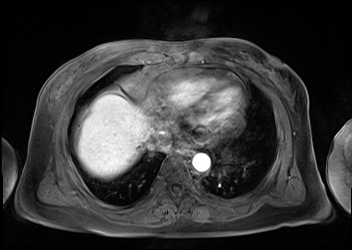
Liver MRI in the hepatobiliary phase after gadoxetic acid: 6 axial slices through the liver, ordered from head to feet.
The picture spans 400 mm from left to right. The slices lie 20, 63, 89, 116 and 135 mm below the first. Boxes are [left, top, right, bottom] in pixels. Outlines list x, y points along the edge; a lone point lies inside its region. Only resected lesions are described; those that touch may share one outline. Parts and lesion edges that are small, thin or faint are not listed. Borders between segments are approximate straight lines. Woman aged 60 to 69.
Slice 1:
Seen here: segments 4, 7 and 8.
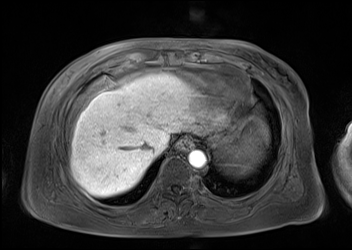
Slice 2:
Seen here: segments 1, 2, 4, 7 and 8.
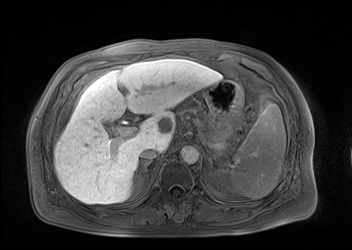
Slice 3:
Seen here: segments 1, 3, 4, 5 and 6. Hepatic lesion at [157, 116, 173, 134], in segment 1, measuring 22 mm on this slice, hypointense to the surrounding liver.
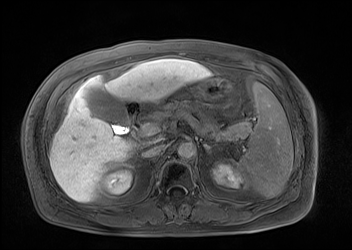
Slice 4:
Seen here: segments 3, 4, 5 and 6.
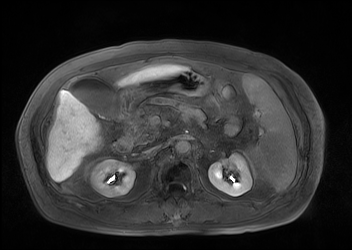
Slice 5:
Seen here: segments 3, 5 and 6.
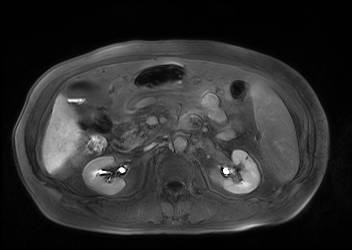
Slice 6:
Seen here: the liver.
Overall: hepatic lesion in segment 1, up to 22 mm across; later resected. Histology of the resected specimen: hepatocellular carcinoma. Non-tumoral liver on pathology: fibrosis or cirrhosis.